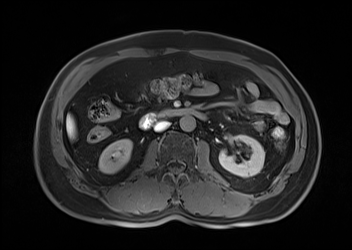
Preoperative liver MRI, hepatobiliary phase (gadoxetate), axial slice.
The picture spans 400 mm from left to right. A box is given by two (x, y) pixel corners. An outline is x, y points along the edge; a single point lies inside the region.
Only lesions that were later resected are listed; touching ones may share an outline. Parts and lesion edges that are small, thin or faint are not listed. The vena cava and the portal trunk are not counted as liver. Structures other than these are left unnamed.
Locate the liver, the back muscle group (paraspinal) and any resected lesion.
The liver lies at outline (67, 114) (70, 114) (70, 116) (72, 117) (75, 124) (75, 136) (74, 136) (72, 139) (69, 139) (69, 137) (67, 135) (67, 129) (66, 128). The right back muscle group (paraspinal) is seen at outline (142, 177) (152, 177) (158, 181) (166, 181) (169, 184) (171, 190) (164, 206) (158, 209) (144, 211) (129, 211) (120, 209) (108, 201) (107, 193) (109, 191) (132, 183). The left back muscle group (paraspinal) lies at outline (197, 180) (209, 181) (218, 185) (224, 191) (244, 195) (249, 199) (247, 209) (243, 213) (230, 217) (225, 215) (199, 213) (189, 209) (185, 206) (180, 197) (180, 186) (185, 182) (193, 182).